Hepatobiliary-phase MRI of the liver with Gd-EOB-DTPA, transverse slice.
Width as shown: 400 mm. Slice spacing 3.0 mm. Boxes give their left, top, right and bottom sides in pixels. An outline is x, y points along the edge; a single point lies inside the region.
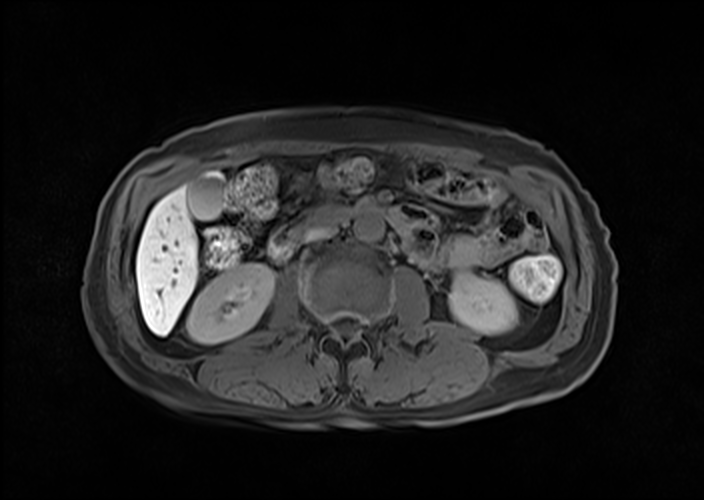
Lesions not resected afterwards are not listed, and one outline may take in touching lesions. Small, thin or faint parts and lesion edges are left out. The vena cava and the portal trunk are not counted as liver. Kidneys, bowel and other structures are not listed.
Liver: outline (182, 186) (185, 186) (189, 221) (197, 236) (197, 277) (193, 291) (181, 306) (169, 333) (156, 335) (148, 327) (138, 299) (136, 254) (154, 206). The right paraspinal muscle group (erector spinae) occupies outline (282, 346) (301, 346) (312, 368) (318, 356) (329, 356) (335, 362) (331, 385) (319, 392) (317, 403) (232, 401) (202, 387) (198, 379) (202, 364) (224, 354) (259, 358). The left paraspinal muscle group (erector spinae) is seen at outline (450, 344) (473, 344) (483, 360) (483, 379) (453, 401) (406, 405) (402, 403) (403, 399) (398, 399) (368, 405) (359, 391) (350, 391) (348, 370) (356, 360) (369, 360) (377, 370) (384, 354) (419, 362) (429, 358) (436, 348).